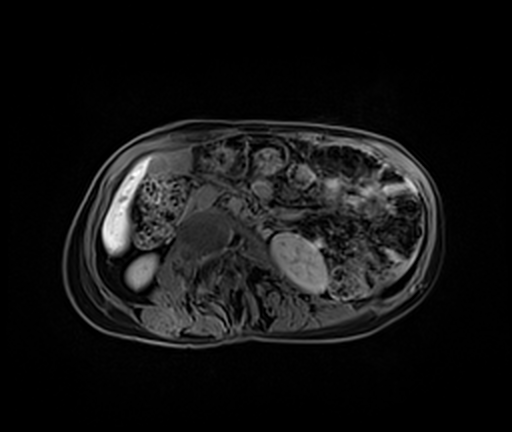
Gd-EOB-DTPA MRI, hepatobiliary phase, before liver resection, axial image.
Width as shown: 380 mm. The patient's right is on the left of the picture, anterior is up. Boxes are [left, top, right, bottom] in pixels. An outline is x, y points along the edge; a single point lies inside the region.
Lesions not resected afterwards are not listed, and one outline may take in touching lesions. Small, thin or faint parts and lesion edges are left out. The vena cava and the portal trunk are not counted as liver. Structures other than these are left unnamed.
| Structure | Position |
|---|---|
| liver | outline 140,162 147,163 145,164 145,171 137,182 125,208 123,245 115,251 110,251 104,241 106,216 122,182 |
| paraspinal muscle group (erector spinae) | outline 210,302 225,312 225,337 192,335 182,329 175,339 168,339 148,331 142,325 142,310 146,306 185,310 189,316 192,310 209,310 and outline 244,292 249,292 259,306 259,319 255,325 252,325 252,316 250,315 250,308 248,307 248,302 244,297 and outline 262,282 271,286 267,290 270,294 279,292 282,300 291,296 309,304 308,296 315,294 320,300 343,300 355,311 323,327 270,331 274,318 266,313 256,291 256,284 |